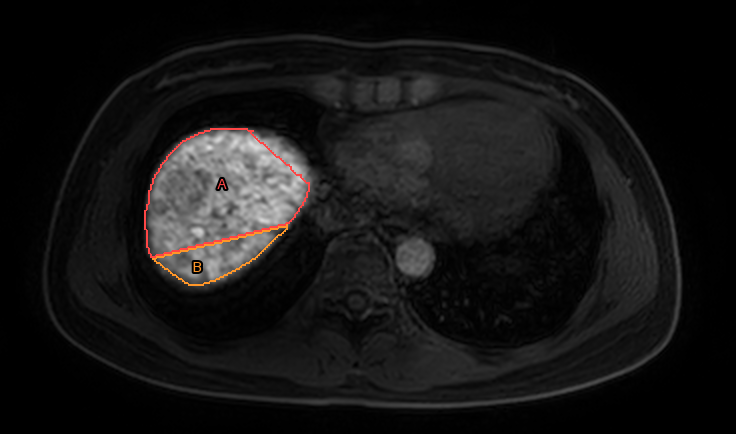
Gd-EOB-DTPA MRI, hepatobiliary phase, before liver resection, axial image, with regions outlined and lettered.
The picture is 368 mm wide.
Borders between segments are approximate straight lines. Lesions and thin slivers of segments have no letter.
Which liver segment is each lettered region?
A: segment VIII
B: segment VII